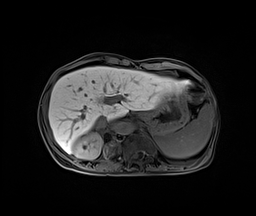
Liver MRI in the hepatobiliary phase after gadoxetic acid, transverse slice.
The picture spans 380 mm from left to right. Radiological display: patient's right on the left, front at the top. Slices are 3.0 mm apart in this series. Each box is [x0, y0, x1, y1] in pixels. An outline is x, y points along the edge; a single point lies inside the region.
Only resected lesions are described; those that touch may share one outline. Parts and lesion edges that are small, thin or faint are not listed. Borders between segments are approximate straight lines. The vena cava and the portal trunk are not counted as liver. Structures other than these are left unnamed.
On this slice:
- Liver: outline 96,66 141,71 177,81 187,81 188,83 180,92 165,95 150,109 129,109 124,115 109,120 102,114 99,115 92,125 75,139 70,147 70,152 67,152 57,142 49,121 49,106 53,88 57,81 63,76 77,70
- Spleen: outline 205,103 209,104 211,107 211,127 209,138 204,147 193,155 187,157 173,157 166,154 157,142 158,138 174,134 196,119 202,105